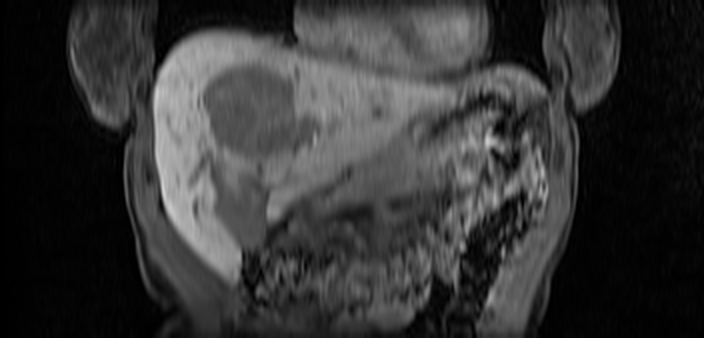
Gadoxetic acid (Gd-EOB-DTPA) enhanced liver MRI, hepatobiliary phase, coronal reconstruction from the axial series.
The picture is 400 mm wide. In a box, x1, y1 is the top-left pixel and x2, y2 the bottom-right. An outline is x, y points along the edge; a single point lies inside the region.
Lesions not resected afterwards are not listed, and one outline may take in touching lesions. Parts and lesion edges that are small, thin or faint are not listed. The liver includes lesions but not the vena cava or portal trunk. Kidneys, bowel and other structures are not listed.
The liver occupies outline 199,32 234,32 252,37 257,48 301,48 303,63 430,74 449,93 411,115 390,147 371,147 315,194 285,200 278,221 268,220 270,191 256,188 254,173 213,163 213,209 241,254 237,278 221,279 172,225 154,157 160,64. Lesion: outline 241,63 284,63 287,74 297,75 295,120 299,135 295,146 289,149 289,157 236,157 234,152 216,141 210,112 202,98 208,88 206,80 226,74 229,69 238,69, longest diameter 64 mm here, hypointense relative to the liver.